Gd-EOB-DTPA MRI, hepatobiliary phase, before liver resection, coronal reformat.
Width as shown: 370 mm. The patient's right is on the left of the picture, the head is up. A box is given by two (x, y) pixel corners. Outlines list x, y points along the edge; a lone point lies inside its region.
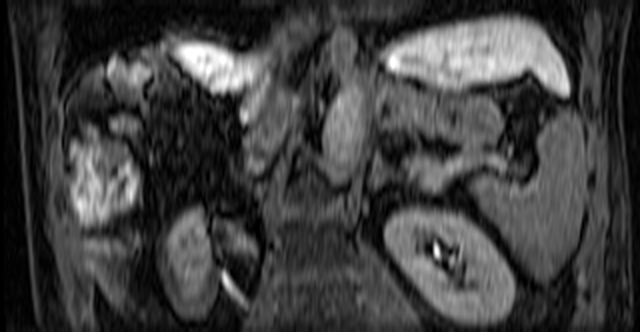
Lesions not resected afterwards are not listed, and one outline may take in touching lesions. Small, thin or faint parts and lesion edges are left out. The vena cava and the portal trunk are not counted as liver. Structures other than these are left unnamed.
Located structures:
- Liver: outline (188, 42) (205, 42) (207, 47) (218, 47) (239, 62) (250, 62) (253, 68) (251, 81) (243, 82) (240, 87) (225, 87) (223, 92) (220, 87) (203, 82) (184, 66) (180, 48) (186, 47) and outline (482, 16) (523, 16) (525, 21) (542, 26) (545, 40) (567, 73) (567, 92) (556, 92) (535, 72) (520, 72) (518, 77) (503, 77) (500, 82) (433, 82) (417, 72) (397, 72) (390, 66) (392, 48) (409, 36) (430, 31) (433, 26) (480, 21)
- Spleen: outline (561, 114) (574, 114) (579, 125) (581, 206) (575, 219) (575, 242) (550, 274) (539, 274) (488, 211) (484, 188) (476, 182) (534, 187) (540, 175) (540, 136) (550, 120)
No resected lesion lies on this slice.